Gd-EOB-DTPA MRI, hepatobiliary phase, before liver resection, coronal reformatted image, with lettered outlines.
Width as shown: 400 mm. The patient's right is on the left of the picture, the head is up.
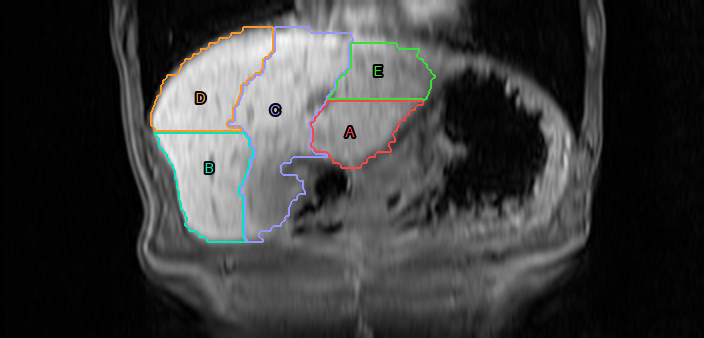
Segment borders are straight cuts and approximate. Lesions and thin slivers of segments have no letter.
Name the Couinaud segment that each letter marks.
A: Couinaud segment III
B: Couinaud segment V
C: Couinaud segment IV
D: Couinaud segment VIII
E: Couinaud segment II